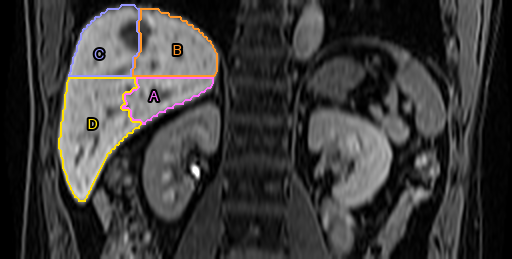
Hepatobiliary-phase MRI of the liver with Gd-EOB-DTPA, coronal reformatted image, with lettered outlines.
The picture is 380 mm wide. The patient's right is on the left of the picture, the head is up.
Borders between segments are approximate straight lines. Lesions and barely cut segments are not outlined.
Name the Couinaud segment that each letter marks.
A: segment VI (right posterior section, inferior)
B: segment VII (right posterior section, superior)
C: segment VIII (right anterior section, superior)
D: segment V (right anterior section, inferior)